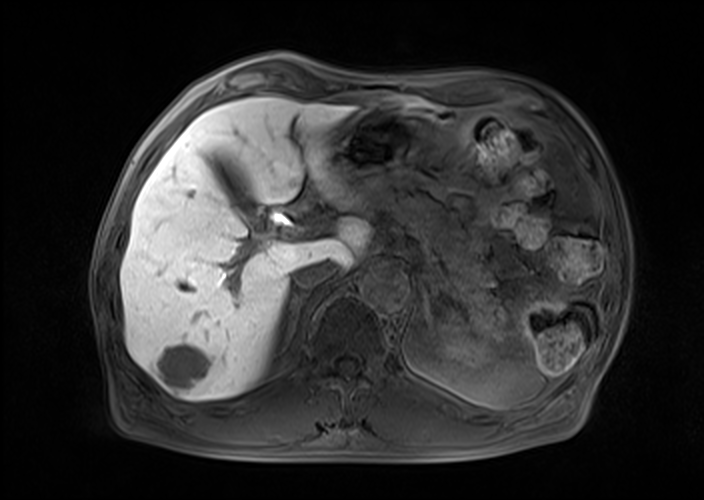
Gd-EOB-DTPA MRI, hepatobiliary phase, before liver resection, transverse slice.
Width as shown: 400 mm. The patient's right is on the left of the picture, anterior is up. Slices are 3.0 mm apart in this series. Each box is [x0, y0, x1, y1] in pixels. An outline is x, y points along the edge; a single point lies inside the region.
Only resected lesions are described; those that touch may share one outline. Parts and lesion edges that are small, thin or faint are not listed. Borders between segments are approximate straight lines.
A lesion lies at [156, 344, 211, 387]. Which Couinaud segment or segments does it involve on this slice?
Segment 6.
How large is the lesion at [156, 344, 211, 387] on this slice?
About 32 mm.
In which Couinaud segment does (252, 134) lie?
Segment 4.
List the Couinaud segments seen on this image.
Segments 1, 3, 4, 5 and 6.
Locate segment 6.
Outline 122,288 287,288 287,299 257,379 231,397 186,401 158,385 128,353 124,339.
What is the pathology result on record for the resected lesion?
Hepatic metastasis.